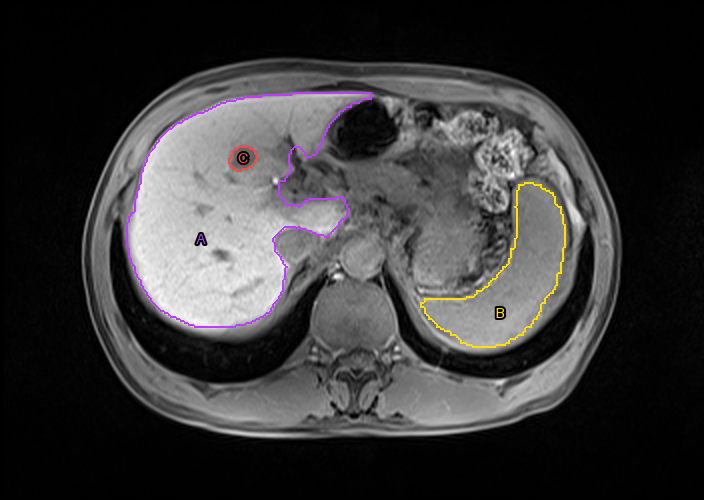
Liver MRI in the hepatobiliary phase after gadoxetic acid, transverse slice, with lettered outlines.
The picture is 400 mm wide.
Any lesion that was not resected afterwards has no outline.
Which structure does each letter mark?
A: liver
B: spleen
C: liver lesion (later resected)